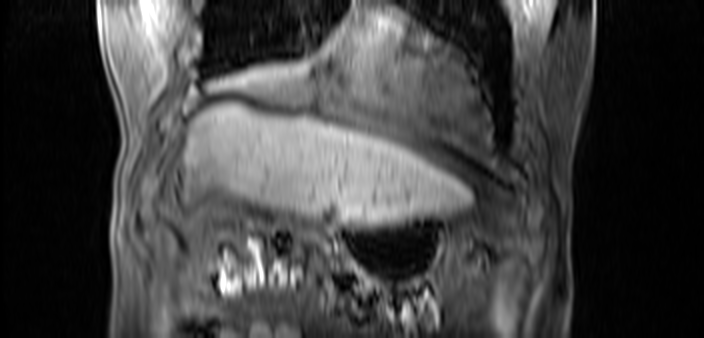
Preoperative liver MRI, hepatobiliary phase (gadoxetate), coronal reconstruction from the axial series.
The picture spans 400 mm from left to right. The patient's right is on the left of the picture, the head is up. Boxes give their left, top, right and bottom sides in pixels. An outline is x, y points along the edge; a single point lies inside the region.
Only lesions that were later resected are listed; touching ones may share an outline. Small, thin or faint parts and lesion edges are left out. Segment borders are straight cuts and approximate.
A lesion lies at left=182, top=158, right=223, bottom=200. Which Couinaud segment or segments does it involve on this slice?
Segment V, partly also segment VIII.
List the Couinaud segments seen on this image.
Segments II, III, IV, V and VIII.
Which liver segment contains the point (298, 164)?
Segment IV (left medial section).
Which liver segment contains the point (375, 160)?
Segment II (left lateral section, superior).